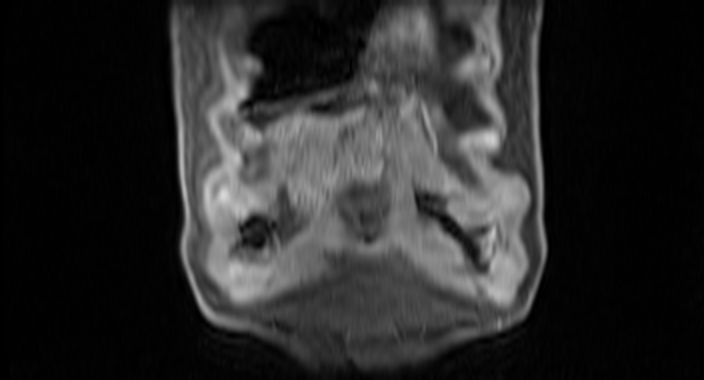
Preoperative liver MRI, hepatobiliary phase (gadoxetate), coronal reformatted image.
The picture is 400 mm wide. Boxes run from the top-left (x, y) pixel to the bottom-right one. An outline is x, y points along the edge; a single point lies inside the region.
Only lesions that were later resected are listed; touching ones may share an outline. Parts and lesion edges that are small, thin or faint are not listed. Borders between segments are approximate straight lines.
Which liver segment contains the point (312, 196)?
Segment III.
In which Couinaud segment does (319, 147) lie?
Segment III.
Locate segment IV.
(281, 134).
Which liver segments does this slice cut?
Segments III and IV.
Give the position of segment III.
(319, 147) and (312, 196).